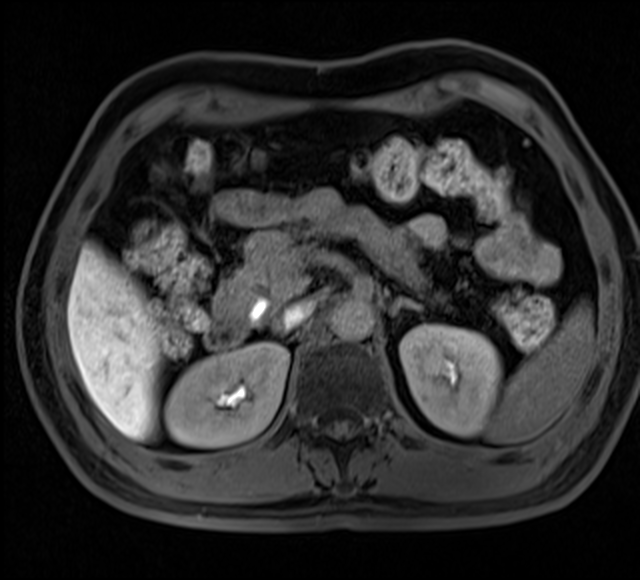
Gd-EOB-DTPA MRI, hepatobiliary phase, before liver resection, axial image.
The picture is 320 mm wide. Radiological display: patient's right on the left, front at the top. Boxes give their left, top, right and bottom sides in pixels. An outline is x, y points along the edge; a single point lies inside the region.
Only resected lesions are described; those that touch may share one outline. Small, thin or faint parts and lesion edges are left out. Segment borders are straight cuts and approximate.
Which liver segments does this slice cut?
Couinaud segments V and VI.
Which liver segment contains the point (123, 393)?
Couinaud segment VI.
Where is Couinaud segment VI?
Outline (144, 360) (153, 360) (149, 370) (151, 423) (143, 437) (130, 437) (98, 407) (82, 372).
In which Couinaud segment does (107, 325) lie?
Couinaud segment V.